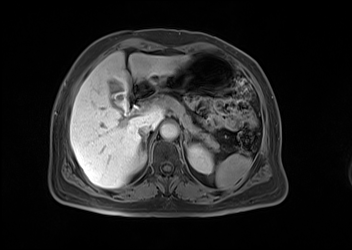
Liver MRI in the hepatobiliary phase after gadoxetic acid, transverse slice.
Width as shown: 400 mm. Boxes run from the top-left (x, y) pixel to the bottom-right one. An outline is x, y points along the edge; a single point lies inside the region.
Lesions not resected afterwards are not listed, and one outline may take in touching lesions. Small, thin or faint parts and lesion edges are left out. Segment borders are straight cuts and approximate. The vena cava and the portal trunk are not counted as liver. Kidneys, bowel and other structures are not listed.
{"liver": "outline 116,51 124,54 124,70 127,75 113,74 108,80 112,107 126,121 142,115 154,106 164,108 164,117 155,128 141,125 137,129 140,136 137,163 125,184 103,188 89,180 76,159 70,141 70,121 73,102 83,81 102,60 and box (128, 52) to (189, 82)", "spleen": "(216, 154) to (248, 186)"}
No lesion that was later resected is cut by this slice.